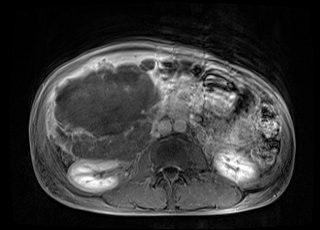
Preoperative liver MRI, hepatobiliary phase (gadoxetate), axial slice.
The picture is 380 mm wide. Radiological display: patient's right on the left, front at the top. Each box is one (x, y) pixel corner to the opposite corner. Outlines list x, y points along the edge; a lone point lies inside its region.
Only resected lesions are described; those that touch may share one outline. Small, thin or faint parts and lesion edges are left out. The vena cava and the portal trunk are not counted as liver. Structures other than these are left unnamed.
The liver occupies (46, 52) to (172, 161). The right paraspinal musculature is seen at (106, 186) to (165, 209). The left paraspinal musculature occupies (176, 181) to (240, 209). The hepatic lesion lies at (51, 58) to (164, 161), 154 mm across on this slice, hypointense to the surrounding liver.